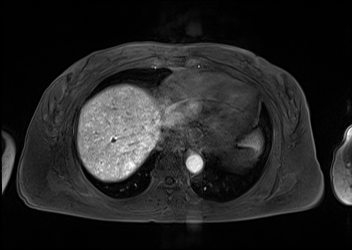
Preoperative liver MRI, hepatobiliary phase (gadoxetate), axial image.
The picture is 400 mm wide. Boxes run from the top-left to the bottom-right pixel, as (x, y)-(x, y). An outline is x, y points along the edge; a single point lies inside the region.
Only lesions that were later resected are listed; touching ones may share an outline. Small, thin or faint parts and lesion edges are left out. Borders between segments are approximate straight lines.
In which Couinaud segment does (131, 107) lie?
Segment IV (left medial section).
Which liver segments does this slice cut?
Segments IV, VII and VIII.
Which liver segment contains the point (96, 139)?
Segment VIII (right anterior section, superior).